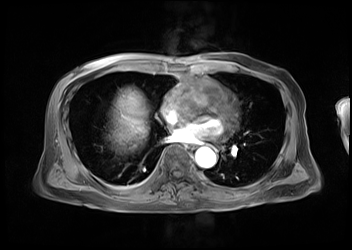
Hepatobiliary-phase MRI of the liver with Gd-EOB-DTPA, axial image.
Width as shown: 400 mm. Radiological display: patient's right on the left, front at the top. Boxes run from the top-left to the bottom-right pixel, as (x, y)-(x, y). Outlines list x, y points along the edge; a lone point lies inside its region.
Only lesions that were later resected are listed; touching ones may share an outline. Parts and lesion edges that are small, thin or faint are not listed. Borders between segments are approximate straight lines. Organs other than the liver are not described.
On this slice:
- S7: outline (141, 146) (142, 146) (138, 150) (132, 153) (119, 153) (112, 149) (116, 149) (117, 148) (140, 147)
- S8: outline (128, 86) (137, 87) (147, 99) (149, 107) (148, 134) (143, 145) (111, 148) (107, 141) (110, 106) (115, 94) (122, 88)